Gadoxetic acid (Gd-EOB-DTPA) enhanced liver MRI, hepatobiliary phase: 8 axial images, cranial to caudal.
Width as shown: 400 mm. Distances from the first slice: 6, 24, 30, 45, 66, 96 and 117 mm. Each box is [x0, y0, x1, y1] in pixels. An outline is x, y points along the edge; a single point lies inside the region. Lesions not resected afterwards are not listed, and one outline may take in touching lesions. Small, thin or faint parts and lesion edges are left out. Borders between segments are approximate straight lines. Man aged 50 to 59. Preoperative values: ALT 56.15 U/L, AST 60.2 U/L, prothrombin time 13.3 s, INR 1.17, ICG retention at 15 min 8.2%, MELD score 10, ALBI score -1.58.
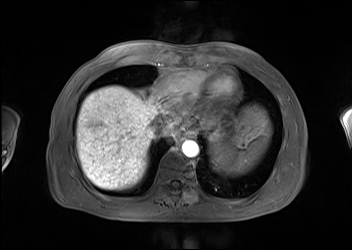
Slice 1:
Seen here: segments IV, VII and VIII. Focal liver lesion at [86, 119, 103, 128], lying in segment VIII, measuring 21 mm on this slice, hypointense to the surrounding liver.
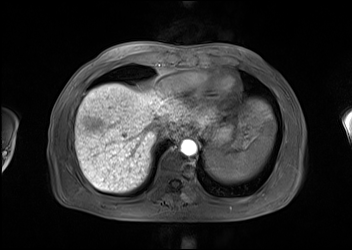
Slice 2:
Seen here: segments II, IV, VII and VIII. Focal liver lesion at [79, 114, 108, 134], located in segment VIII, 35 mm across on this slice, hypointense to the surrounding liver.
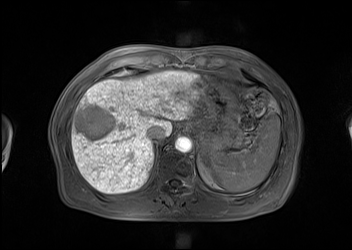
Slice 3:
Seen here: segments I, II, IV, VII and VIII. Focal liver lesion at [75, 104, 115, 141], in segment VIII, 48 mm across on this slice, hypointense to the surrounding liver.
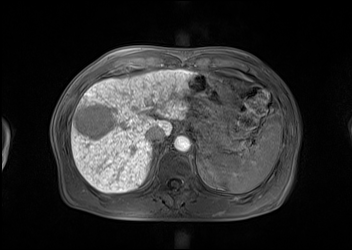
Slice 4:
Seen here: segments I, II, IV, VII and VIII. Focal liver lesion at [73, 103, 115, 140], located in segment VIII, measuring 49 mm on this slice, darker than the surrounding parenchyma.
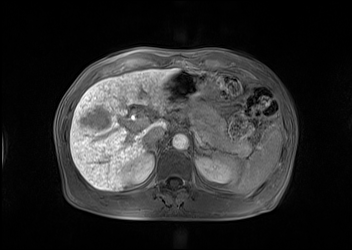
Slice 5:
Seen here: segments I, III, IV, V and VI. Focal liver lesion at [80, 104, 112, 131], in segment V, measuring 38 mm on this slice, darker than the surrounding parenchyma.
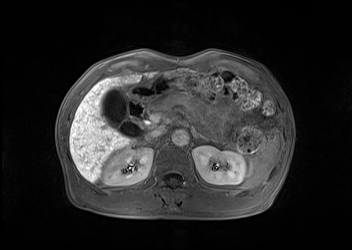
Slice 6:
Seen here: segments IV, V and VI.
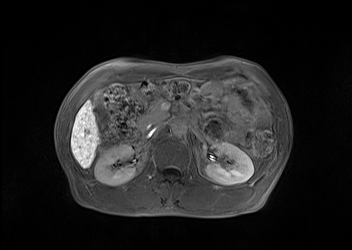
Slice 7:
Seen here: the liver.
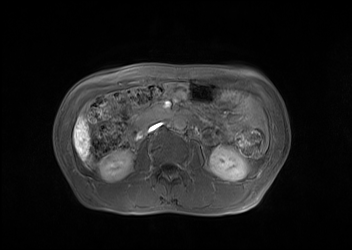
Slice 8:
Seen here: the liver.
Overall: focal liver lesion in segment VIII with extension into segment V, up to 49 mm across; later resected. Pathology result on record: hepatocellular carcinoma. Pathology of the surrounding liver: fibrosis or cirrhosis.
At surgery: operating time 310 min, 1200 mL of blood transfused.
Outcome: post-hepatectomy liver failure, grade B/C.